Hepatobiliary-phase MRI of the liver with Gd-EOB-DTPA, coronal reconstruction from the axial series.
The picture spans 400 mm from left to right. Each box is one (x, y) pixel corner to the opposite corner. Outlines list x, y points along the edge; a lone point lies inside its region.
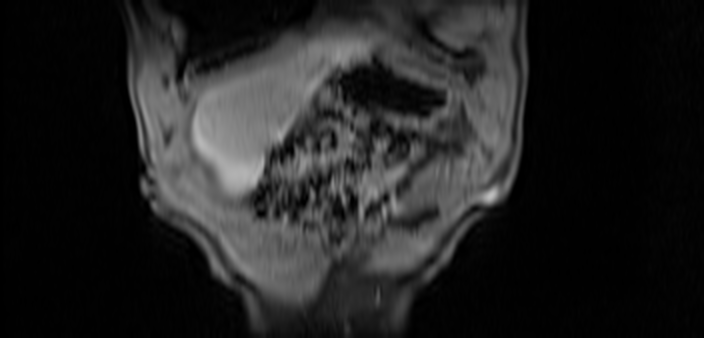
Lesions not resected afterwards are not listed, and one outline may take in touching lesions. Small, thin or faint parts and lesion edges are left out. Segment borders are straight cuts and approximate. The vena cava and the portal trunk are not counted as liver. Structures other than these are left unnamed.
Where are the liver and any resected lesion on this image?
The liver is seen at outline 313,37 362,37 369,46 360,57 339,62 325,75 278,142 267,138 253,175 255,188 245,189 243,194 226,194 220,188 226,183 220,170 194,141 198,101 212,85 288,58.
This slice passes through no resected lesion.